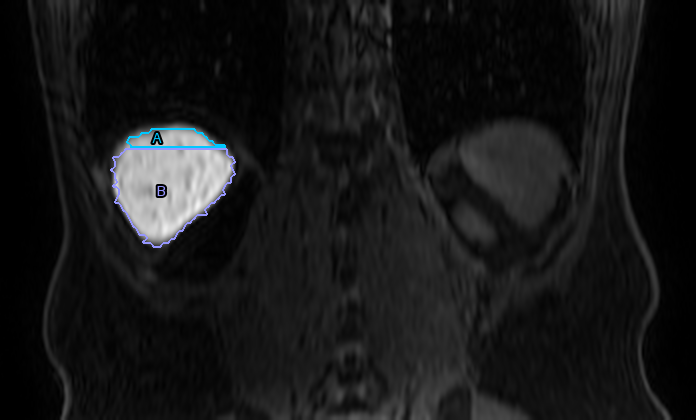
Gd-EOB-DTPA MRI, hepatobiliary phase, before liver resection, coronal reformat, with regions outlined and lettered.
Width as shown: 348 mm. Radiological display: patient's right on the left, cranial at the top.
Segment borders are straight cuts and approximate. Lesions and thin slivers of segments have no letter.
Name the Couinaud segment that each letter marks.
A: segment VII
B: segment VI